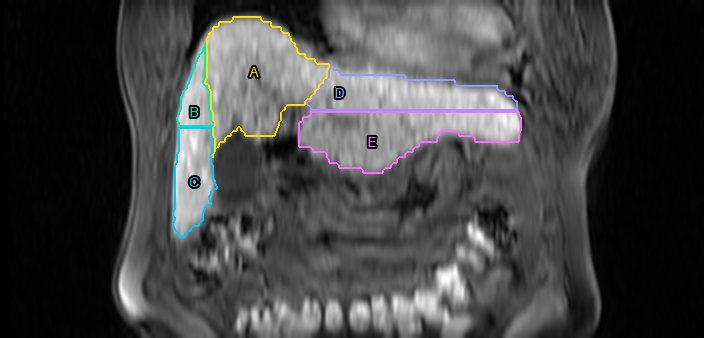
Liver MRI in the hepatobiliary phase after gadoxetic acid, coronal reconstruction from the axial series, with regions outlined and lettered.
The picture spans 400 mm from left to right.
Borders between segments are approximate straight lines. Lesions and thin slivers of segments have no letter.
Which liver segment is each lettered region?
A: S4
B: S8
C: S5
D: S2
E: S3